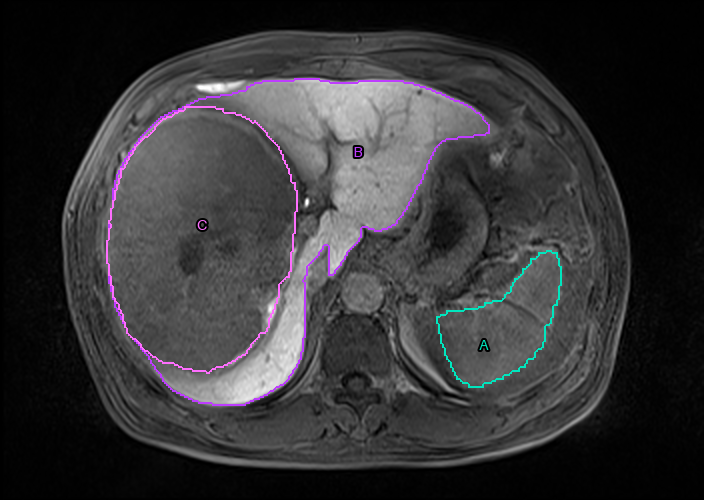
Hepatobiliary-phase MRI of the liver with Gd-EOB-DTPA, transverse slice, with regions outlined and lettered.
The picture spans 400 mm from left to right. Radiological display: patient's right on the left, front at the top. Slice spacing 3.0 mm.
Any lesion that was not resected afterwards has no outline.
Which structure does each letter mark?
A: spleen
B: liver
C: hepatic lesion (later resected)